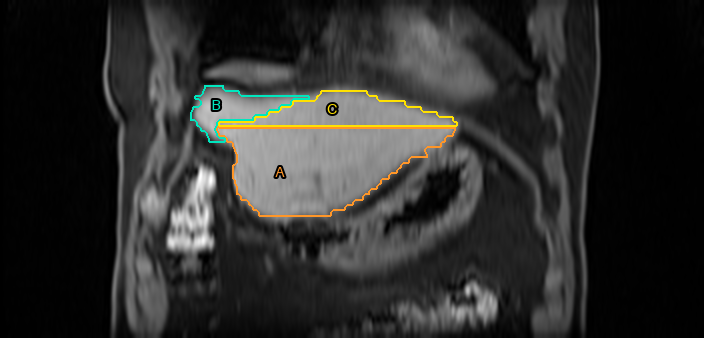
Gd-EOB-DTPA MRI, hepatobiliary phase, before liver resection, coronal reformatted image, with lettered outlines.
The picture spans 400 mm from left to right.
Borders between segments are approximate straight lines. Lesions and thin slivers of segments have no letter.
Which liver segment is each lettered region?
A: segment III
B: segment IV
C: segment II